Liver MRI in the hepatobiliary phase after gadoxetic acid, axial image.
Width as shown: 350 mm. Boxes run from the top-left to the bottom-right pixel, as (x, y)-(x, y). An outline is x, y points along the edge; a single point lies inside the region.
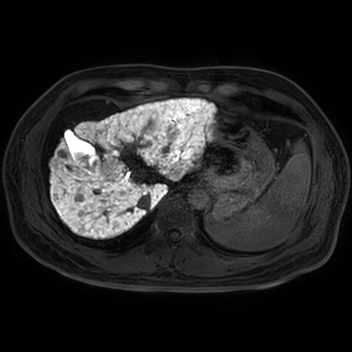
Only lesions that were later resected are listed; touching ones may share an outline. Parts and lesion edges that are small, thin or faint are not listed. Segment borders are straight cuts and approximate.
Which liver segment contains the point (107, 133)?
S4.
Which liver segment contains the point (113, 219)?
S7.
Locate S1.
Outline (157, 183) (165, 184) (167, 187) (167, 191) (155, 205) (152, 206) (150, 196) (147, 194) (141, 194) (140, 187) (142, 185) (153, 185).
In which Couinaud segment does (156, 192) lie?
S1.
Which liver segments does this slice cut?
S1, S3, S4, S7 and S8.